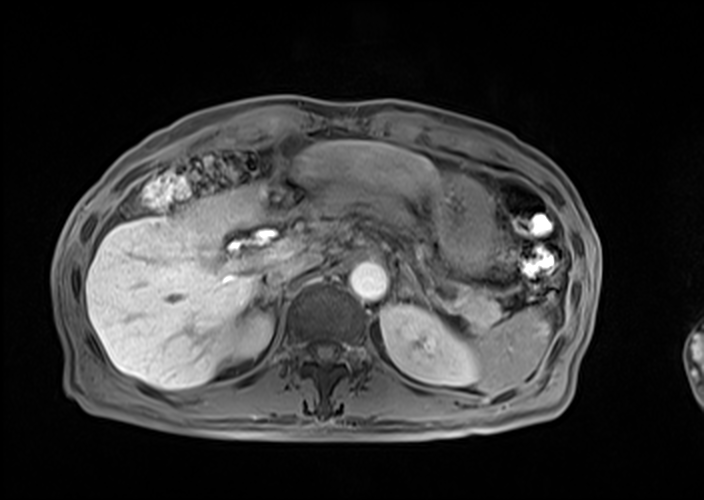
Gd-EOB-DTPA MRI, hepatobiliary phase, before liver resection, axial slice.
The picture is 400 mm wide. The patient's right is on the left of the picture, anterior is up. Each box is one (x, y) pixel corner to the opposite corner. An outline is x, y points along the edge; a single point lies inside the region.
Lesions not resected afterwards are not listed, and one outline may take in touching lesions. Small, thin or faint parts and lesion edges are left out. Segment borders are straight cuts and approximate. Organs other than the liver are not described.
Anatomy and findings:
- Segment III: (388, 167)
- Segment IV: (218, 214)
- Segment VII: (182, 345)
- Segment VIII: (148, 263)
No lesion that was later resected is cut by this slice.